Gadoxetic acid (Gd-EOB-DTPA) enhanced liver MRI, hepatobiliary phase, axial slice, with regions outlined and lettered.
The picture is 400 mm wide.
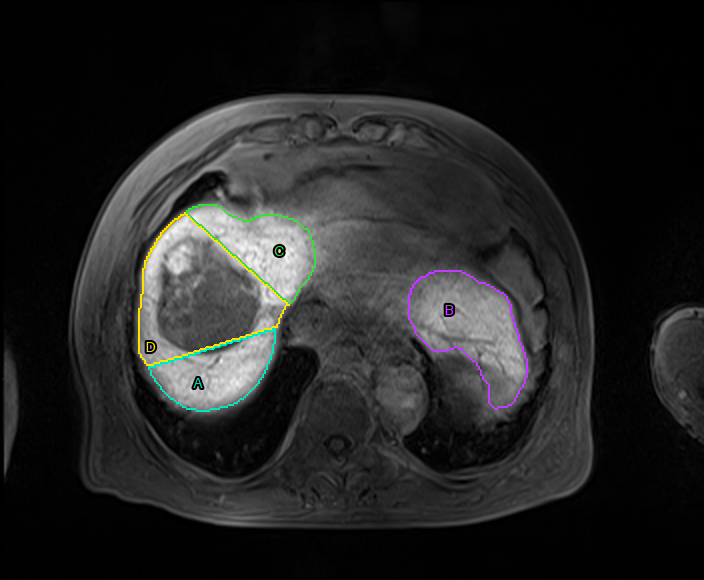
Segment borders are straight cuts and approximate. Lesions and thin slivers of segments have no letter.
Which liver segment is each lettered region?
A: S7
B: S2
C: S4
D: S8